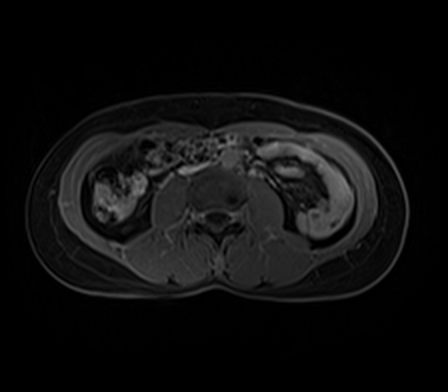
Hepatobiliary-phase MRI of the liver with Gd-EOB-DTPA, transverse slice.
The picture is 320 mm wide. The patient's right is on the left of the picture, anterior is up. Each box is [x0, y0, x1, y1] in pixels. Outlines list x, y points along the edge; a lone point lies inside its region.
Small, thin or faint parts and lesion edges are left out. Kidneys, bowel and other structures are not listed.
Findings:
- Right back muscle group (paraspinal): [120, 234, 213, 285]
- Left back muscle group (paraspinal): [226, 236, 309, 285]